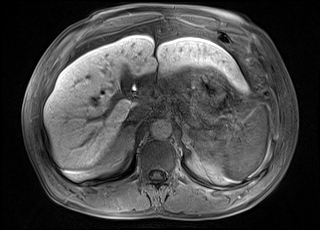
Preoperative liver MRI, hepatobiliary phase (gadoxetate), transverse slice.
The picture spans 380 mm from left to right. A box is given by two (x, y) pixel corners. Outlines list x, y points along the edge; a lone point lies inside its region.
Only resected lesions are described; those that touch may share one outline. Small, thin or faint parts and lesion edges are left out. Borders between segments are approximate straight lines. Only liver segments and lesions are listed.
{"segment 3": "outline (189, 37) (209, 41) (223, 49) (235, 62) (246, 88) (239, 88) (222, 71) (212, 65) (185, 65) (173, 71) (166, 73) (162, 72) (159, 68) (157, 56) (158, 47) (169, 41)", "segment 4": "outline (134, 35) (146, 36) (152, 40) (153, 51) (151, 55) (155, 61) (154, 69) (140, 74) (134, 73) (129, 67) (122, 67) (111, 49) (110, 44) (125, 37)", "segment 5": "outline (107, 45) (109, 46) (121, 66) (121, 71) (117, 82) (120, 87) (121, 93) (127, 101) (129, 101) (128, 108) (78, 96) (60, 90) (54, 90) (57, 79) (64, 69) (86, 53)", "segment 6": "(44, 91)-(128, 168)"}
No lesion that was later resected is cut by this slice.